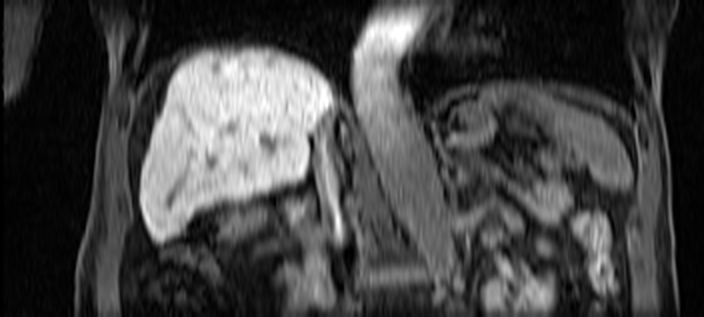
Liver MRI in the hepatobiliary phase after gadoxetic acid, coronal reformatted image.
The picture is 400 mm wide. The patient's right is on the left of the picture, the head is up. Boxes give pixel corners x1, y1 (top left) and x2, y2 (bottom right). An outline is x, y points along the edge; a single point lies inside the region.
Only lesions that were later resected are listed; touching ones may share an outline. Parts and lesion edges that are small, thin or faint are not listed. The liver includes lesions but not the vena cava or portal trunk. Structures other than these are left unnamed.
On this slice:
- Liver: outline 216,48 277,48 279,53 288,53 300,63 308,63 321,75 329,91 329,104 307,133 307,162 300,179 295,179 292,184 269,184 267,194 251,194 248,200 213,200 210,205 197,205 179,231 157,242 142,209 142,170 166,104 168,85 176,70 197,53 214,53
- Spleen: outline 553,106 570,106 605,122 623,149 623,162 629,170 620,189 607,189 592,178 584,159 576,157 556,130
No lesion that was later resected is cut by this slice.